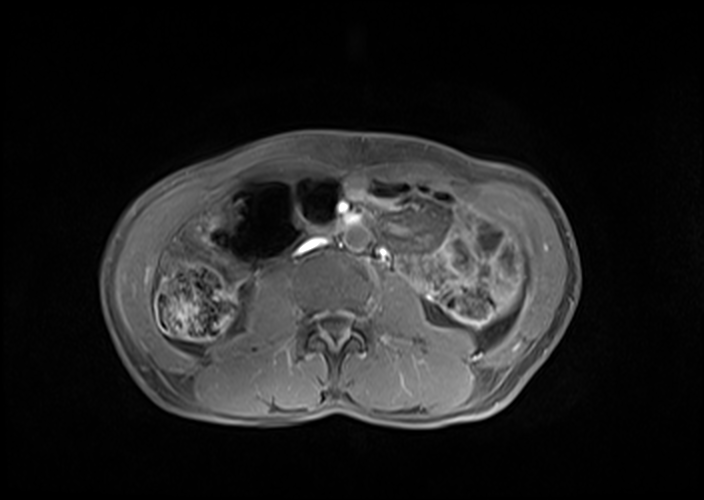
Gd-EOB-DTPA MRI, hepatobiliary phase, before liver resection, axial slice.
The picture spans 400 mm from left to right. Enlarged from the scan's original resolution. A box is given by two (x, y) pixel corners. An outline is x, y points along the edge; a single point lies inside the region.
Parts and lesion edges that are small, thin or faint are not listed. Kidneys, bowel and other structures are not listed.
The right paraspinal muscle group (erector spinae) is seen at (200, 334)-(329, 411). The left paraspinal muscle group (erector spinae) lies at (346, 338)-(477, 411).